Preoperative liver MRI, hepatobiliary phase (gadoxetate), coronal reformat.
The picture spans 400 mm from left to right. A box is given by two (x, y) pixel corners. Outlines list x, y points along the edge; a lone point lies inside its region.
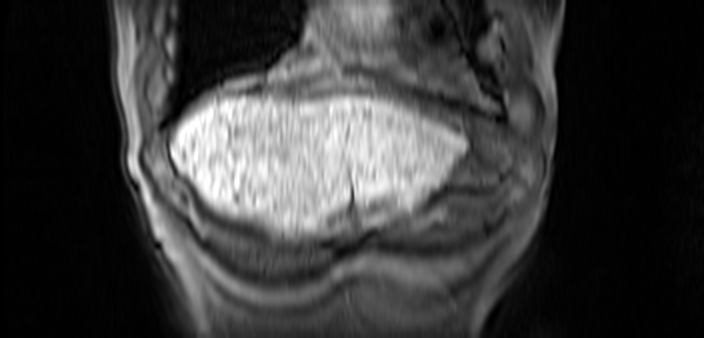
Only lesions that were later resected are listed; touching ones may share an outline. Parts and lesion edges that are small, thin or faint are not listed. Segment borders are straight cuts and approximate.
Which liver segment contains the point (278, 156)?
Segment IV (left medial section).
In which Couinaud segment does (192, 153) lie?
Segment VIII (right anterior section, superior).
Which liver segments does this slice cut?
Segments II, III, IV, V and VIII.